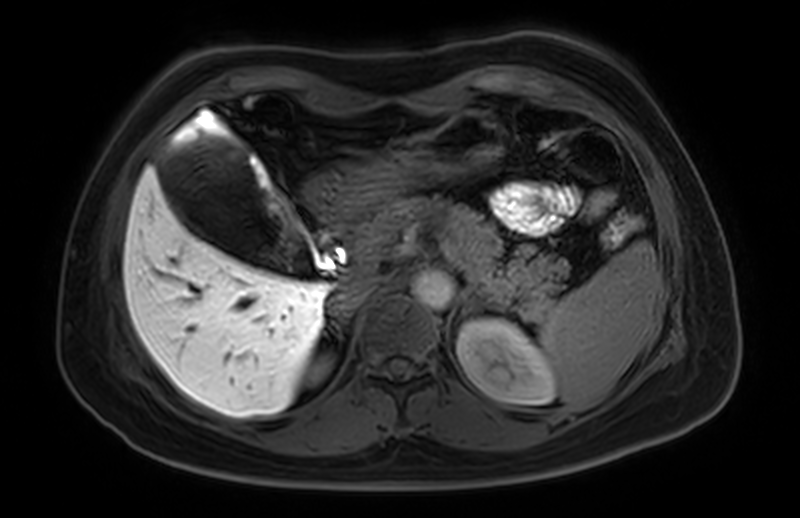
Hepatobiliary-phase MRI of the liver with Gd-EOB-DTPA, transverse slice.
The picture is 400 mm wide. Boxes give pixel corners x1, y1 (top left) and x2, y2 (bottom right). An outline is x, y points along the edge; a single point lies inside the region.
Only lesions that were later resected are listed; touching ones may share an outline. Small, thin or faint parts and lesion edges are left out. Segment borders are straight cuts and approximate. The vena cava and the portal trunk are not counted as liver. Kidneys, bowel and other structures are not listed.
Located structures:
- Liver: x1=124 y1=168 x2=325 y2=417
- Spleen: x1=544 y1=242 x2=653 y2=403
- Right back muscle group (paraspinal): x1=262 y1=390 x2=395 y2=453
- Left back muscle group (paraspinal): outline 430,384 437,386 442,406 454,403 450,392 457,390 492,420 543,422 547,424 545,433 539,441 523,447 476,447 442,439 433,425 414,425 406,413 408,400